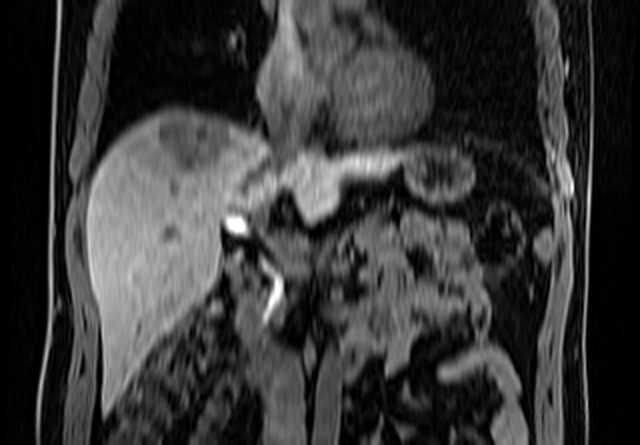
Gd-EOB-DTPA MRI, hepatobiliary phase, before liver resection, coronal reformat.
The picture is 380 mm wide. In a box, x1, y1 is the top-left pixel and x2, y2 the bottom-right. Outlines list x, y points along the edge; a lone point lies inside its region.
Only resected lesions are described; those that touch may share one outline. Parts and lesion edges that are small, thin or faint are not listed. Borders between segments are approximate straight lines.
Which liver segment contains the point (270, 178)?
Segment IV (left medial section).
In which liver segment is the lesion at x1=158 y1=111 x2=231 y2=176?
Segment VIII.
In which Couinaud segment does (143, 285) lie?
Segment V (right anterior section, inferior).
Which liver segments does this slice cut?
Segments II, IV, V and VIII.
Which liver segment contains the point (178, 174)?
Segment VIII (right anterior section, superior).
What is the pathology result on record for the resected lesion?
Hepatocellular carcinoma.